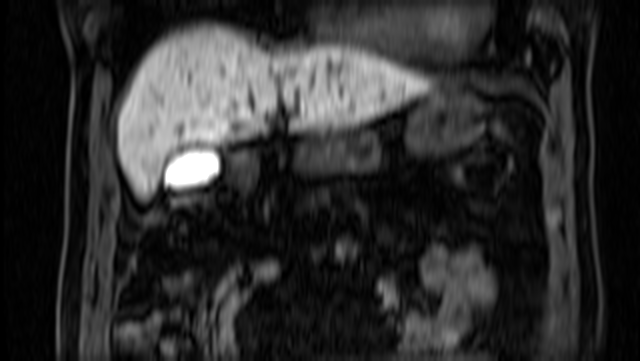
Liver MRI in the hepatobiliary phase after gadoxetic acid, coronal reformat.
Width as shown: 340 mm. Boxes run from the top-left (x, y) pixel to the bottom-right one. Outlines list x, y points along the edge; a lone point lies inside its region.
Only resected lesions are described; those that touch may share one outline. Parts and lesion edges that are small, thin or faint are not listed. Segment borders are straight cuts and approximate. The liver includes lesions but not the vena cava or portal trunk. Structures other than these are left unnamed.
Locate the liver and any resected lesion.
Liver: outline 205,23 232,28 265,56 283,45 354,45 361,56 422,73 435,94 359,123 348,140 303,140 288,133 292,114 281,112 266,134 241,134 222,146 173,146 155,170 153,195 137,202 116,150 130,74 161,39.
This slice passes through no resected lesion.